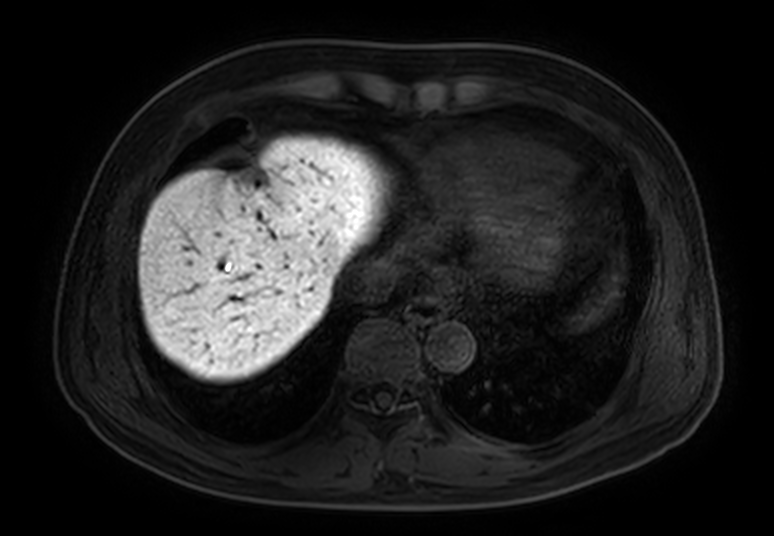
Gd-EOB-DTPA MRI, hepatobiliary phase, before liver resection, axial slice.
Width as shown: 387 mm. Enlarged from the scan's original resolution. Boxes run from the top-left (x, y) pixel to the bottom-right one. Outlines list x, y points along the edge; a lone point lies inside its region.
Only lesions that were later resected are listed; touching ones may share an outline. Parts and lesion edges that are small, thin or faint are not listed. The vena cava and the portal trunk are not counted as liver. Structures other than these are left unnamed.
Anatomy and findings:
- Liver: (140, 132) to (407, 379)
This slice passes through no resected lesion.